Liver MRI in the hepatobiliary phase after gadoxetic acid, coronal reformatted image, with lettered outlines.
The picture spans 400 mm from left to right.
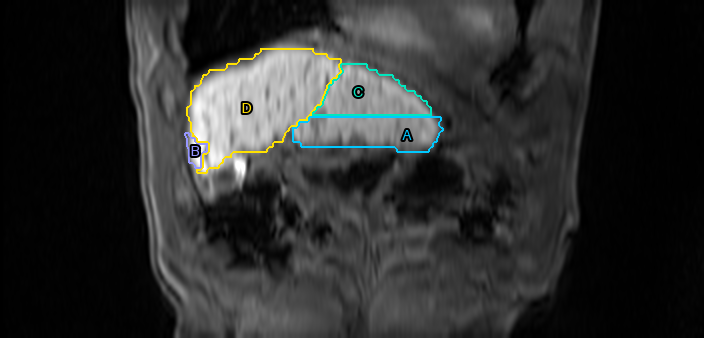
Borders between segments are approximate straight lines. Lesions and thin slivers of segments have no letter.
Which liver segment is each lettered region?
A: Couinaud segment III
B: Couinaud segment V
C: Couinaud segment II
D: Couinaud segment IV